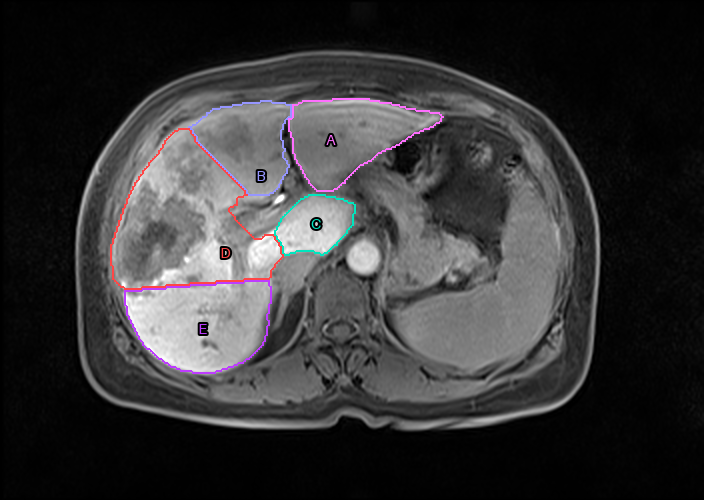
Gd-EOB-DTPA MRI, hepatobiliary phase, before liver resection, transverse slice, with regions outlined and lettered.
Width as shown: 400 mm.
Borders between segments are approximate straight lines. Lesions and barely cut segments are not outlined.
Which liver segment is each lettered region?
A: Couinaud segment III
B: Couinaud segment IV
C: Couinaud segment I
D: Couinaud segment V
E: Couinaud segment VI